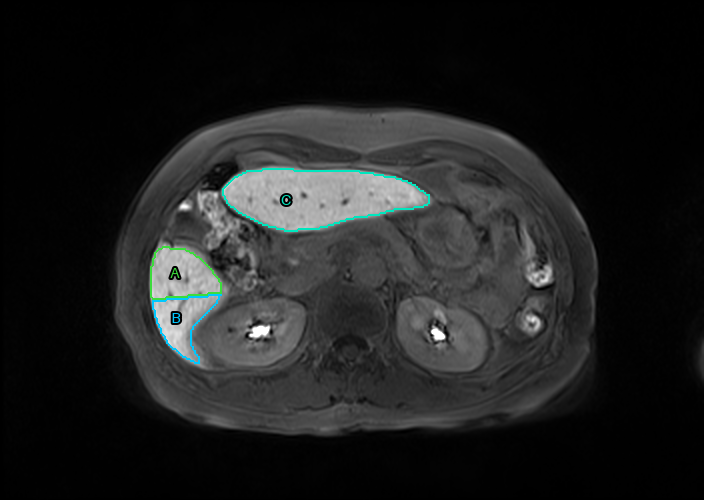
Gadoxetic acid (Gd-EOB-DTPA) enhanced liver MRI, hepatobiliary phase, axial image, with lettered outlines.
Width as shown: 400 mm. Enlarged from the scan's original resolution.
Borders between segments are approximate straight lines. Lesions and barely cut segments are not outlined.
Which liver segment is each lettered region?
A: segment V
B: segment VI
C: segment III